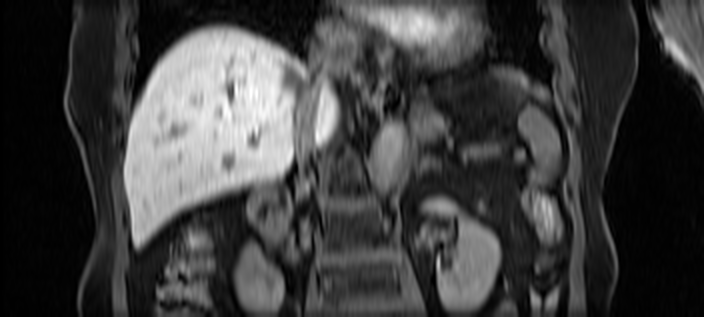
Preoperative liver MRI, hepatobiliary phase (gadoxetate), coronal reformat.
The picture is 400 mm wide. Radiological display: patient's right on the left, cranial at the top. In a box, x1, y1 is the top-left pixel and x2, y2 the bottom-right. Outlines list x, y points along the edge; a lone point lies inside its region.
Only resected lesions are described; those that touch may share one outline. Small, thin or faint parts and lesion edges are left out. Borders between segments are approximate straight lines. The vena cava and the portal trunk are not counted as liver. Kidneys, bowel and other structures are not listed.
The liver occupies x1=124 y1=26 x2=299 y2=247 and x1=318 y1=90 x2=337 y2=142. The spleen lies at x1=518 y1=106 x2=559 y2=184.
No lesion that was later resected is cut by this slice.